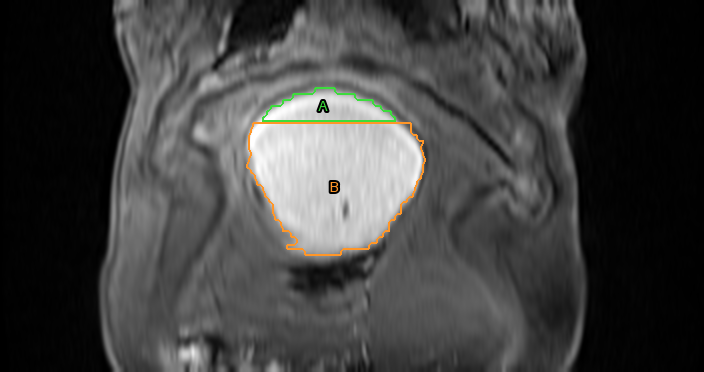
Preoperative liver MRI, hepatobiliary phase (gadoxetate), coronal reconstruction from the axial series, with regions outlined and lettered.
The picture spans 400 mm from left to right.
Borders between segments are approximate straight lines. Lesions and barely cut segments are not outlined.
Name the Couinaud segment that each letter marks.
A: segment 2
B: segment 3